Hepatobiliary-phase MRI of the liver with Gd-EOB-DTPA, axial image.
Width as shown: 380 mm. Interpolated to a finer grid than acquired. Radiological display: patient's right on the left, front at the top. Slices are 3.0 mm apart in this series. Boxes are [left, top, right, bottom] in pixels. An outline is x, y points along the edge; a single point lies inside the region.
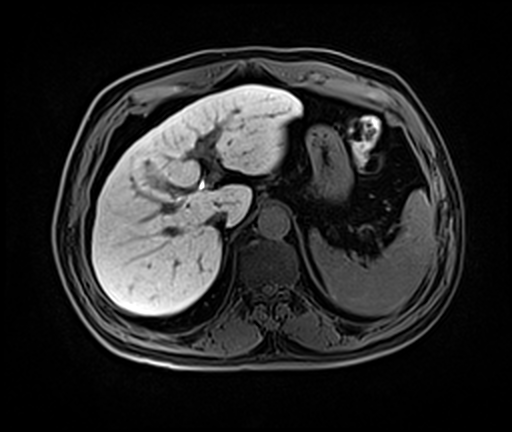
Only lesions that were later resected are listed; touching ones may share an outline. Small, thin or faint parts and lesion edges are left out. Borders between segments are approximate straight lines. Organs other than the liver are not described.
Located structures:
- Segment I: (234, 200)
- Segment III: (253, 141)
- Segment IV: (161, 154)
- Segment VII: (161, 276)
- Segment VIII: (130, 209)
No resected lesion lies on this slice.